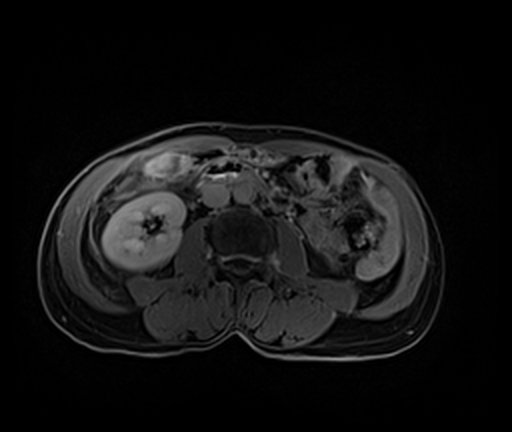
Preoperative liver MRI, hepatobiliary phase (gadoxetate), transverse slice.
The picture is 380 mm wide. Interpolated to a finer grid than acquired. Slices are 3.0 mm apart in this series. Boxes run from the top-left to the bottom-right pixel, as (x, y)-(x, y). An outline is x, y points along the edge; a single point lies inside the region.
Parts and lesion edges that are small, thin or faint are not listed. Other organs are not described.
Findings:
- Right paraspinal musculature: outline (190, 276) (193, 276) (191, 285) (181, 291) (194, 300) (202, 293) (202, 280) (206, 290) (212, 286) (227, 288) (229, 321) (209, 339) (200, 339) (196, 337) (197, 331) (188, 329) (179, 337) (160, 341) (146, 329) (144, 310)
- Left paraspinal musculature: outline (260, 290) (273, 294) (270, 302) (278, 292) (286, 304) (292, 298) (315, 298) (331, 306) (335, 317) (299, 347) (282, 345) (282, 338) (300, 339) (285, 329) (262, 341) (256, 332) (264, 322) (250, 327) (246, 321) (250, 298)